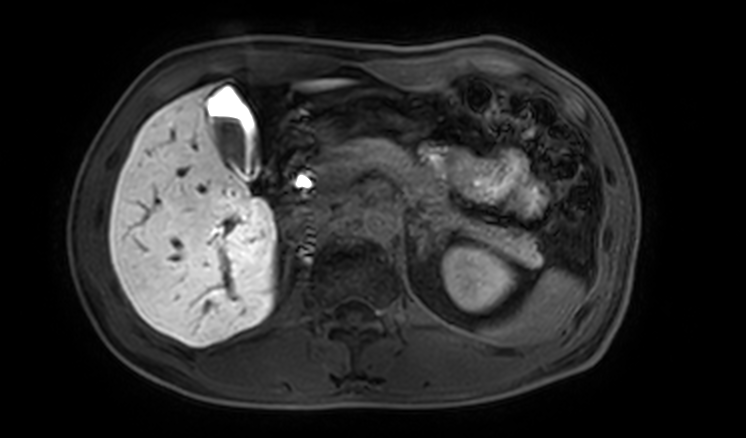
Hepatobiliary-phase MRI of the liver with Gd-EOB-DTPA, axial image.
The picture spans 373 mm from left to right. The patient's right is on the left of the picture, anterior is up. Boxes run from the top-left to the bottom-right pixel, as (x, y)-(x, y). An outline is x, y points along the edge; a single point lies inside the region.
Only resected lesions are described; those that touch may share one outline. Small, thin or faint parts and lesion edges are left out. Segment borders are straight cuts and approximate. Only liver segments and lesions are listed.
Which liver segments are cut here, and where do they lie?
Segment IV occupies outline (212, 84) (219, 85) (207, 96) (205, 102) (207, 121) (203, 124) (207, 128) (211, 145) (158, 113) (164, 104) (169, 104) (186, 90) (192, 88) (203, 90). Segment V occupies (110, 112)-(275, 263). Segment VI is seen at (112, 256)-(275, 349).